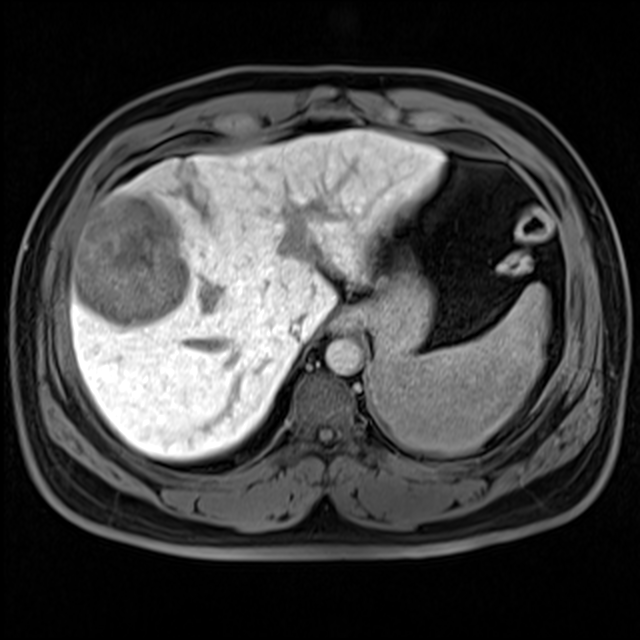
Gd-EOB-DTPA MRI, hepatobiliary phase, before liver resection, transverse slice.
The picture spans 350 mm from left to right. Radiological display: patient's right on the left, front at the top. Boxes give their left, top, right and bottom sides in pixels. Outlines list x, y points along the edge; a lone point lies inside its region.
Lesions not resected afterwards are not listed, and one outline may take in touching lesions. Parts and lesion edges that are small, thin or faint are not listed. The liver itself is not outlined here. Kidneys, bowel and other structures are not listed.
Spleen: outline (530, 286) (539, 286) (545, 294) (545, 335) (539, 369) (521, 401) (465, 449) (434, 451) (396, 435) (374, 407) (374, 370) (386, 362) (409, 362) (471, 348) (502, 325). The lesion occupies outline (146, 190) (187, 220) (183, 245) (193, 270) (193, 293) (175, 313) (153, 325) (114, 331) (78, 303) (70, 277) (74, 248) (88, 218) (102, 202) (118, 192) (141, 196), 80 mm across on this slice.